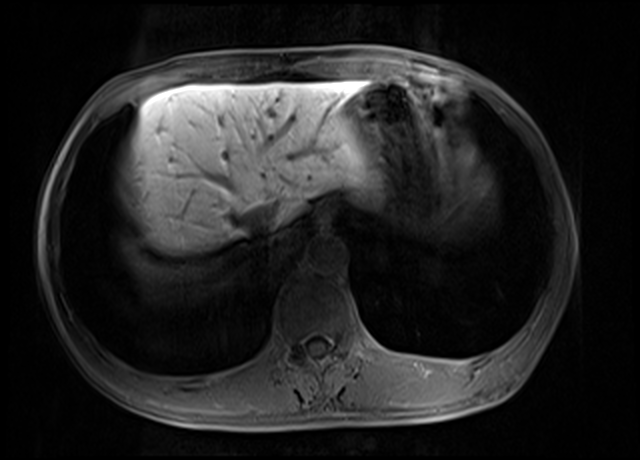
Liver MRI in the hepatobiliary phase after gadoxetic acid, axial slice.
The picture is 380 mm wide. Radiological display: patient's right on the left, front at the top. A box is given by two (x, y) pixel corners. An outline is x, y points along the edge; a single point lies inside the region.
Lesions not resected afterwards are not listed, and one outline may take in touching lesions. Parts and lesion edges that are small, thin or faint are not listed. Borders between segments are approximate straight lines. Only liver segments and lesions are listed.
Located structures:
- Couinaud segment I: (288, 208)
- Couinaud segment II: (305, 145)
- Couinaud segment IV: (214, 122)
- Couinaud segment VII: (183, 235)
- Couinaud segment VIII: (164, 182)